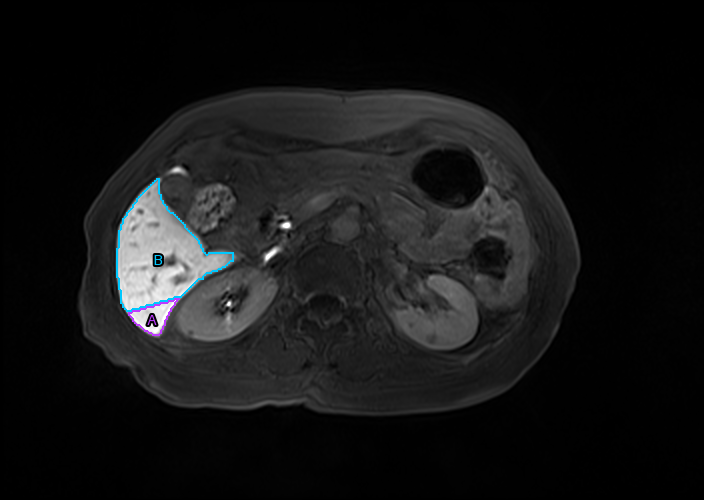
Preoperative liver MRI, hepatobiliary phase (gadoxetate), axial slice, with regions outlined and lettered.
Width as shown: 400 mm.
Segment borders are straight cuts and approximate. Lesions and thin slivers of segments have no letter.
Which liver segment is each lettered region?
A: segment VI (right posterior section, inferior)
B: segment V (right anterior section, inferior)